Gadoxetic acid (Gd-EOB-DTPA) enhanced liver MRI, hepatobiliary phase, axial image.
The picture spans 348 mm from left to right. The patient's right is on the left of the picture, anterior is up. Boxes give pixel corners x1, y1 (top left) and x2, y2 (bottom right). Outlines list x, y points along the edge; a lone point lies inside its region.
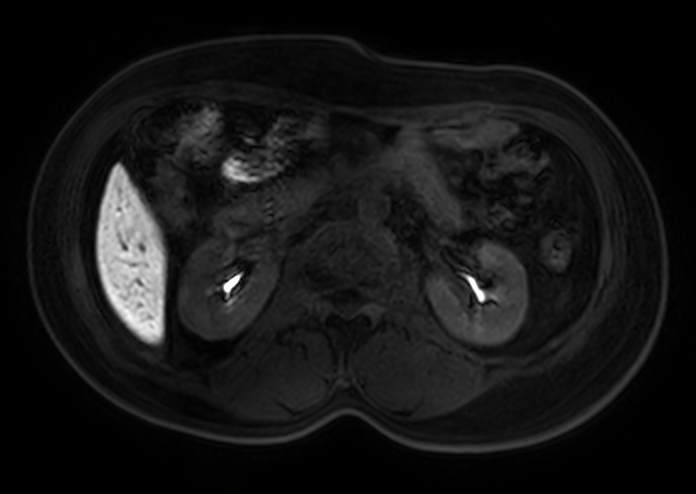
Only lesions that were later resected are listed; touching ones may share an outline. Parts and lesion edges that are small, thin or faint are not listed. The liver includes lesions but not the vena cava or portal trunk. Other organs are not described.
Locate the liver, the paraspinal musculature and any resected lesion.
The liver lies at x1=100 y1=164 x2=161 y2=345. The right paraspinal musculature occupies x1=210 y1=330 x2=331 y2=421. The left paraspinal musculature lies at x1=356 y1=328 x2=479 y2=411.